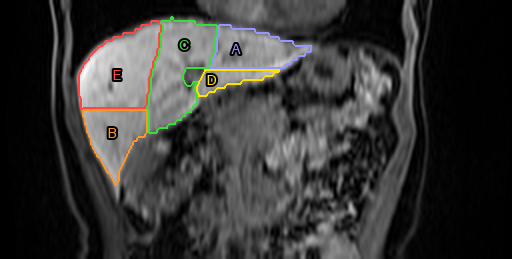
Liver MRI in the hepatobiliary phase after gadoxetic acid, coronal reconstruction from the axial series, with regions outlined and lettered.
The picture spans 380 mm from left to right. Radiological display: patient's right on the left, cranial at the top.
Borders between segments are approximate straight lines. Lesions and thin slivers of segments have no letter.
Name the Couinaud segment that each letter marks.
A: segment II (left lateral section, superior)
B: segment V (right anterior section, inferior)
C: segment IV (left medial section)
D: segment III (left lateral section, inferior)
E: segment VIII (right anterior section, superior)